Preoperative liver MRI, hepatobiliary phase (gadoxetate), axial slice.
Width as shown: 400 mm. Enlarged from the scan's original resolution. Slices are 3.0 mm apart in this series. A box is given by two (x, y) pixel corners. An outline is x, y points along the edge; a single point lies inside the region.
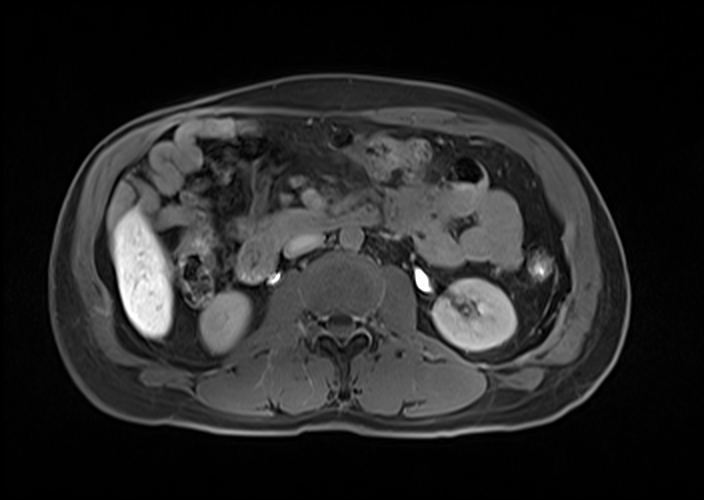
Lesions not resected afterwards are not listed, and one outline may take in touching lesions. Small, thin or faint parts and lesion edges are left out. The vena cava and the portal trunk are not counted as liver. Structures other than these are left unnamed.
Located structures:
- Liver: (114, 204)-(173, 337)
- Right paraspinal musculature: (202, 352)-(339, 413)
- Left paraspinal musculature: (352, 342)-(485, 417)